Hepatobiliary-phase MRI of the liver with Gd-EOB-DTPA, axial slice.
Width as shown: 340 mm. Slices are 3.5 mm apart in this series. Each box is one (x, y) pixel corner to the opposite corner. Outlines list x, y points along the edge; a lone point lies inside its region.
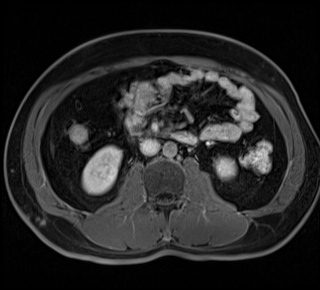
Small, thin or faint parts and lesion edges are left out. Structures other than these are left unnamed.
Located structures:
- Right paraspinal muscle group: outline 150,212 156,217 161,215 163,225 160,237 147,246 108,247 91,239 82,229 84,221 93,215 101,216 108,213 117,219 127,220 134,213 145,215
- Left paraspinal muscle group: outline 189,205 203,208 209,213 219,211 237,213 244,218 247,227 240,236 224,243 210,244 205,242 182,244 171,227 171,215 172,212 185,209